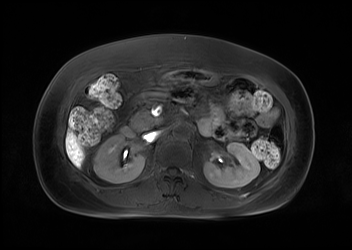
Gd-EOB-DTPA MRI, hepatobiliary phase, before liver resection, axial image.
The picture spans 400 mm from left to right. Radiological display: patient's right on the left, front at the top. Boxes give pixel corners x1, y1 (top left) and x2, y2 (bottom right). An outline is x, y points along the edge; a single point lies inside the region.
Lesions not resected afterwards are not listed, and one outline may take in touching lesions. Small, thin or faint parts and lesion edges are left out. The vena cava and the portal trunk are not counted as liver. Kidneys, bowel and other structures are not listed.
The liver is seen at outline 67,128 71,130 78,143 82,147 83,150 84,158 82,161 80,169 79,169 70,160 70,158 67,155 66,152 65,137 66,136. The right paraspinal muscle group (erector spinae) lies at (149, 193). Left paraspinal muscle group (erector spinae): (194, 196).
No resected lesion lies on this slice.